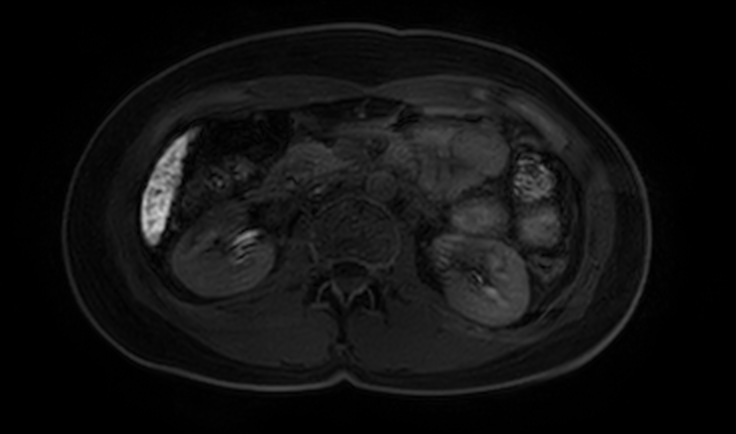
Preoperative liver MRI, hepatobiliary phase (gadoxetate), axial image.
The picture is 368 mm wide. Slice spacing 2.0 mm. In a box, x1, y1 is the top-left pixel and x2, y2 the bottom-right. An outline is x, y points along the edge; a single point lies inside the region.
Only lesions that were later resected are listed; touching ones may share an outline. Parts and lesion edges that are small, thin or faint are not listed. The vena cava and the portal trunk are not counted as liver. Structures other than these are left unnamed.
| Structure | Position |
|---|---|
| liver | outline 186,136 189,136 187,153 183,158 181,173 177,178 175,189 169,198 167,215 157,238 157,245 154,247 146,239 140,223 144,194 150,185 158,160 178,140 |
| right paraspinal muscle group | x1=200 y1=288 x2=339 y2=365 |
| left paraspinal muscle group | x1=354 y1=300 x2=493 y2=367 |